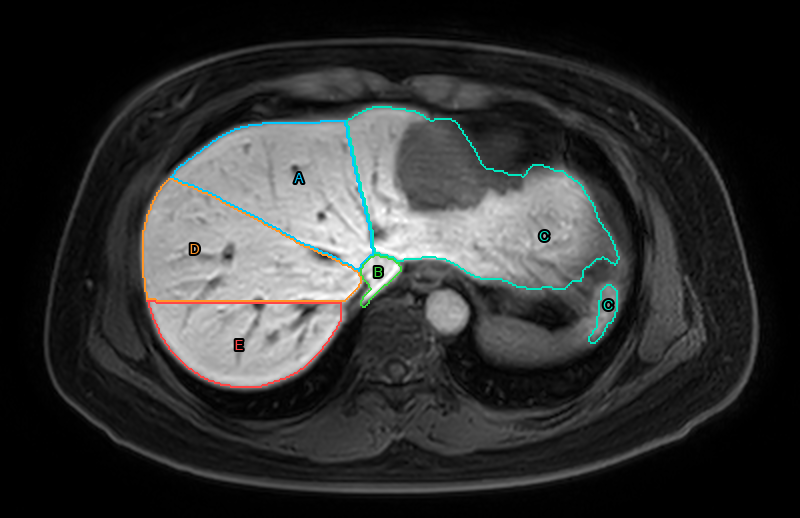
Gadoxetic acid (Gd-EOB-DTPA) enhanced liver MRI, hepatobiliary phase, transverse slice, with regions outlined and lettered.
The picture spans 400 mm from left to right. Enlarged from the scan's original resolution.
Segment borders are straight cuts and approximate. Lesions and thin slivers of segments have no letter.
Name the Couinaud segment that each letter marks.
A: segment IV (left medial section)
B: segment I (caudate lobe)
C: segment II (left lateral section, superior)
D: segment VIII (right anterior section, superior)
E: segment VII (right posterior section, superior)